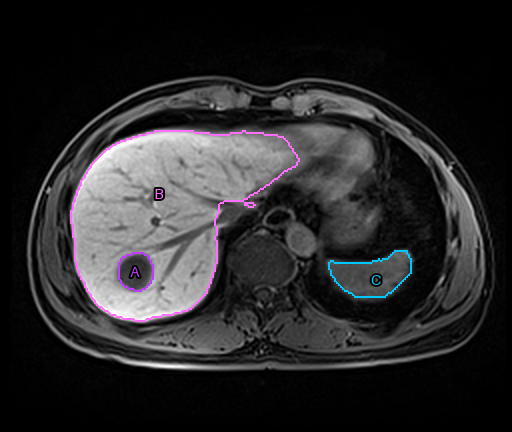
Gadoxetic acid (Gd-EOB-DTPA) enhanced liver MRI, hepatobiliary phase, axial slice, with regions outlined and lettered.
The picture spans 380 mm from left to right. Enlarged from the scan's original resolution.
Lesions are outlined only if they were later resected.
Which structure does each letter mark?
A: hepatic lesion (later resected)
B: liver
C: spleen